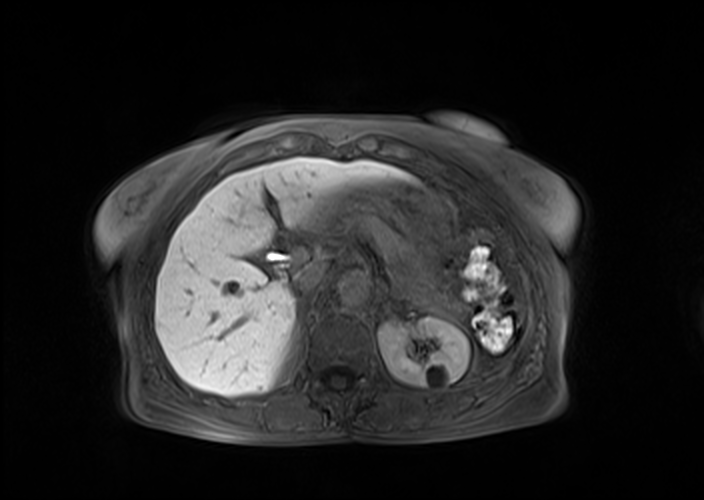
Gd-EOB-DTPA MRI, hepatobiliary phase, before liver resection, axial slice.
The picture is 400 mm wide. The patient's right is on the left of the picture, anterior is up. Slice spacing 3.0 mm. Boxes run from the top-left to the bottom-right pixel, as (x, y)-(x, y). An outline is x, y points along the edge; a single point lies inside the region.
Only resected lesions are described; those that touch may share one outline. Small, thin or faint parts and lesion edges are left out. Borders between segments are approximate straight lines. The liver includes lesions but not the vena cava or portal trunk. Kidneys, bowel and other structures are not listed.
The liver occupies outline (294, 156) (373, 160) (413, 174) (415, 183) (352, 179) (322, 191) (297, 225) (286, 225) (282, 202) (268, 189) (263, 207) (275, 229) (247, 250) (245, 261) (270, 280) (281, 280) (295, 298) (281, 373) (269, 389) (243, 395) (186, 385) (156, 331) (156, 280) (174, 232) (234, 172). The right paraspinal muscle group lies at (293, 412). Left paraspinal muscle group: (394, 410).
This slice passes through no resected lesion.